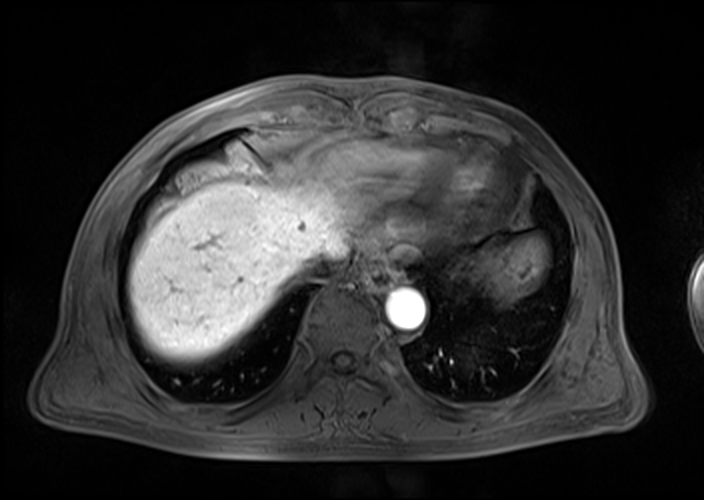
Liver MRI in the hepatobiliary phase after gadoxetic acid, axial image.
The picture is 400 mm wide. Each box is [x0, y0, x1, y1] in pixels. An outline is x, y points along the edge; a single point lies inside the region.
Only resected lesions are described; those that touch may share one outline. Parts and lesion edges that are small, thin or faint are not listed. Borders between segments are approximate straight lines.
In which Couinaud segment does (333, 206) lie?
Couinaud segment II.
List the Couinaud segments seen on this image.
Couinaud segments II, IV, VII and VIII.
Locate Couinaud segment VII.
Outline 276,286 271,301 245,329 221,347 199,357 166,355 152,347 140,329 152,322.